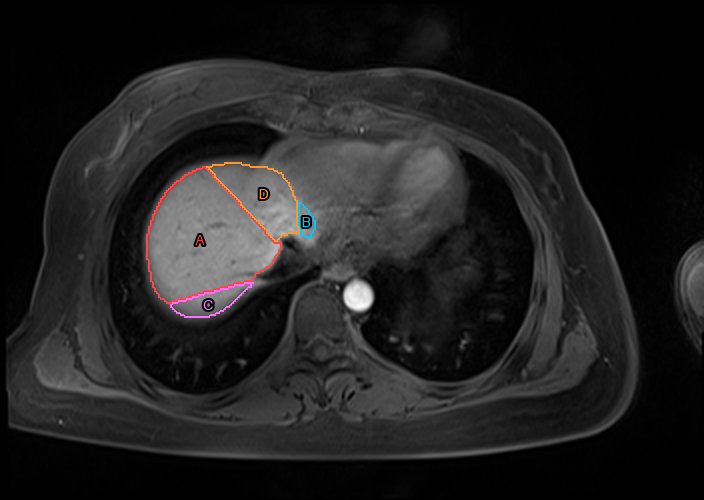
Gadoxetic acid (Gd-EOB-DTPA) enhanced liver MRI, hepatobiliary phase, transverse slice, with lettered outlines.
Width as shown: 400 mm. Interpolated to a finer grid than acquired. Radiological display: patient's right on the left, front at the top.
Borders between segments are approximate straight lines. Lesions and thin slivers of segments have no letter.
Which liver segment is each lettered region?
A: segment 8
B: segment 2
C: segment 7
D: segment 4